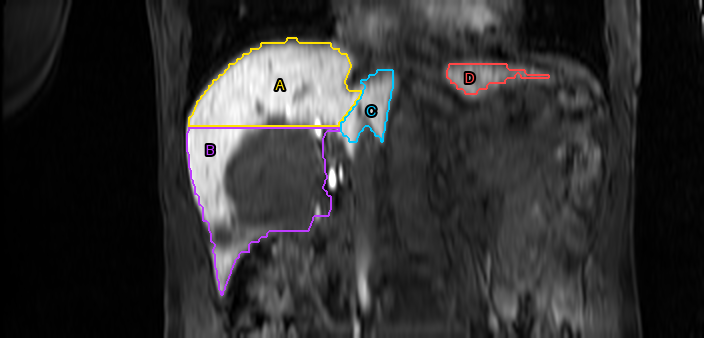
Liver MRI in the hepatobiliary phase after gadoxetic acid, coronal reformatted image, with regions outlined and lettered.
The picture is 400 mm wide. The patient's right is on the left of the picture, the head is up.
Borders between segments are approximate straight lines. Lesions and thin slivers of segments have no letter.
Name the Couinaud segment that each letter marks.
A: S8
B: S5
C: S1
D: S2